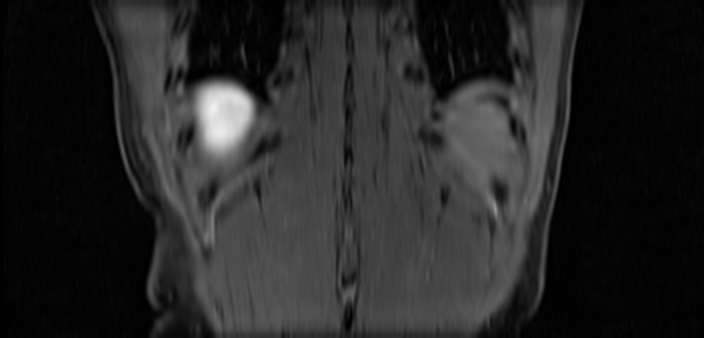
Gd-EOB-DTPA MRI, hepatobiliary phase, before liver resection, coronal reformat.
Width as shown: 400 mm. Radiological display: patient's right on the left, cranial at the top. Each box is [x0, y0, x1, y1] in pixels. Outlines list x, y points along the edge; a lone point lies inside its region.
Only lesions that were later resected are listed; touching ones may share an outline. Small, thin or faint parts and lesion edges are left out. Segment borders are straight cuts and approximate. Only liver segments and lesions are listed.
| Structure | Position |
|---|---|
| segment VII (right posterior section, superior) | (227, 112) |